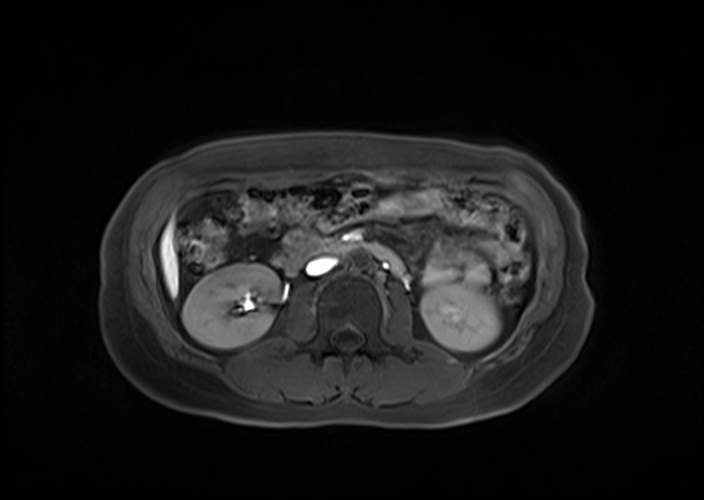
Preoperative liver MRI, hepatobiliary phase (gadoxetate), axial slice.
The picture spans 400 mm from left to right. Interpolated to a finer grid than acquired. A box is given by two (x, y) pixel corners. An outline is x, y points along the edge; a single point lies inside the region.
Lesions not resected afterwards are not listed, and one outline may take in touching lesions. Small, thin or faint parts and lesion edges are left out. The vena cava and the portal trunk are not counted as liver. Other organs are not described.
{"liver": "(160, 216)-(177, 299)", "right paraspinal muscle group (erector spinae)": "(226, 354)-(341, 403)", "left paraspinal muscle group (erector spinae)": "(352, 356)-(467, 403)"}
No lesion that was later resected is cut by this slice.